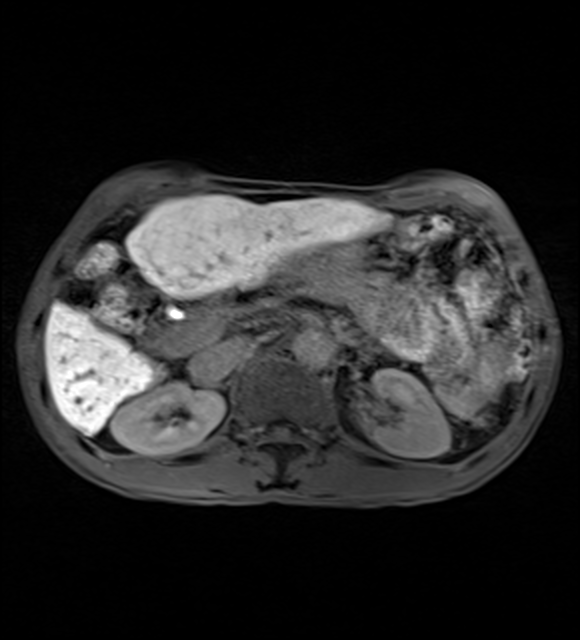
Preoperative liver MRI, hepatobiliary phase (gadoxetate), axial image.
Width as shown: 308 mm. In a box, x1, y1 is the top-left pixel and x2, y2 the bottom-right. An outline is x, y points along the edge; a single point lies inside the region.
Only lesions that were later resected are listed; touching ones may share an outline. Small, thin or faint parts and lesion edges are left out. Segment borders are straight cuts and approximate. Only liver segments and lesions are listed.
Located structures:
- Segment III (left lateral section, inferior): x1=128 y1=196 x2=387 y2=293
- Segment V (right anterior section, inferior): x1=46 y1=304 x2=147 y2=379
- Segment VI (right posterior section, inferior): x1=50 y1=368 x2=151 y2=433